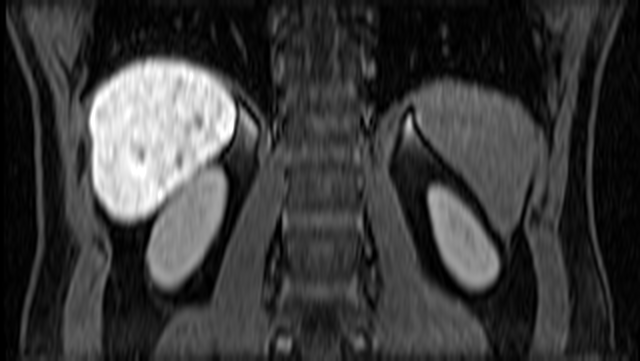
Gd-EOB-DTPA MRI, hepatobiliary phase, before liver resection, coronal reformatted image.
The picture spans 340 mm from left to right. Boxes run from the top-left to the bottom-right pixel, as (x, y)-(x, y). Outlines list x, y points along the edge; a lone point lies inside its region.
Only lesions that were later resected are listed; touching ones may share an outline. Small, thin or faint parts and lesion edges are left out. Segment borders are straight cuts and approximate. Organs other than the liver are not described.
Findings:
- Couinaud segment VI: outline (92, 130) (231, 130) (231, 133) (224, 146) (207, 157) (187, 179) (181, 179) (172, 191) (167, 191) (150, 213) (145, 213) (142, 219) (119, 219) (106, 207) (94, 184)
- Couinaud segment VII: outline (151, 56) (168, 56) (171, 62) (188, 62) (191, 68) (204, 68) (212, 73) (233, 102) (233, 128) (91, 129) (96, 91) (114, 79) (121, 68) (130, 68) (133, 62) (148, 62)
No resected lesion lies on this slice.